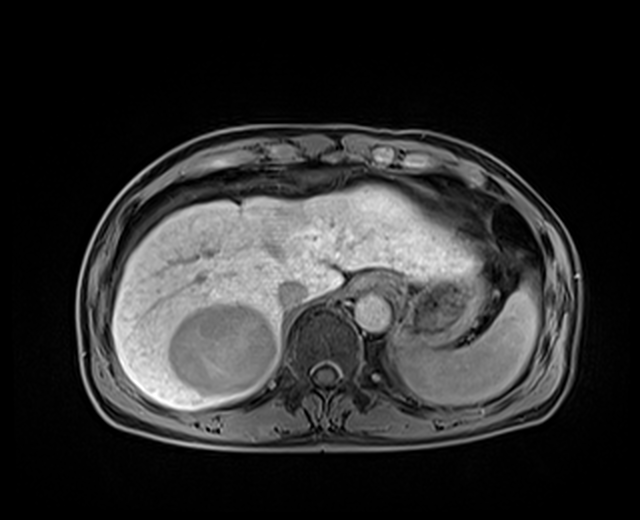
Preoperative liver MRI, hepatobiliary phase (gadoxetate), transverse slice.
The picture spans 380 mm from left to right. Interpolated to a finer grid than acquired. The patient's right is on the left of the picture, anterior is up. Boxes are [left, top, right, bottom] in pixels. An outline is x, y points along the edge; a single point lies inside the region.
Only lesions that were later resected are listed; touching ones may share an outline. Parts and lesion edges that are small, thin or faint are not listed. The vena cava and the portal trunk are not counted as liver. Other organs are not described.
The liver lies at outline 362,184 391,186 483,265 463,277 435,279 360,267 340,271 341,285 317,297 295,277 282,281 275,290 283,304 279,361 253,393 233,403 176,409 130,381 112,337 118,282 128,256 162,218 216,200 241,206 246,198 269,196 295,204. Spleen: outline 516,294 525,294 535,308 535,333 525,359 499,389 473,401 446,401 414,389 404,379 396,365 400,348 423,348 424,352 439,354 477,344 506,313 510,298. Hepatic lesion: [168, 304, 277, 399], longest diameter 66 mm here, hypointense relative to the liver.